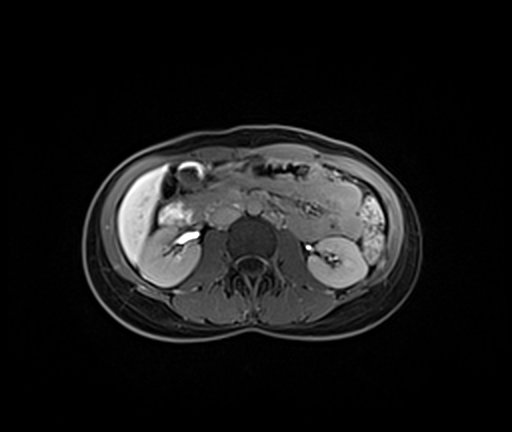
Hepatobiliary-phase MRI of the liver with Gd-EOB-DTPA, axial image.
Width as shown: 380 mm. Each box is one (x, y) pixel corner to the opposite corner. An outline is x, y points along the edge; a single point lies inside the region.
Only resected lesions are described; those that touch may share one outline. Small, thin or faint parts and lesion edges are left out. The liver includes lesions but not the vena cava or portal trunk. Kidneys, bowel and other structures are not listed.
The liver lies at (120, 168) to (163, 263). The right back muscle group (paraspinal) lies at (172, 282) to (247, 323). The left back muscle group (paraspinal) is seen at (262, 282) to (335, 323).
This slice passes through no resected lesion.